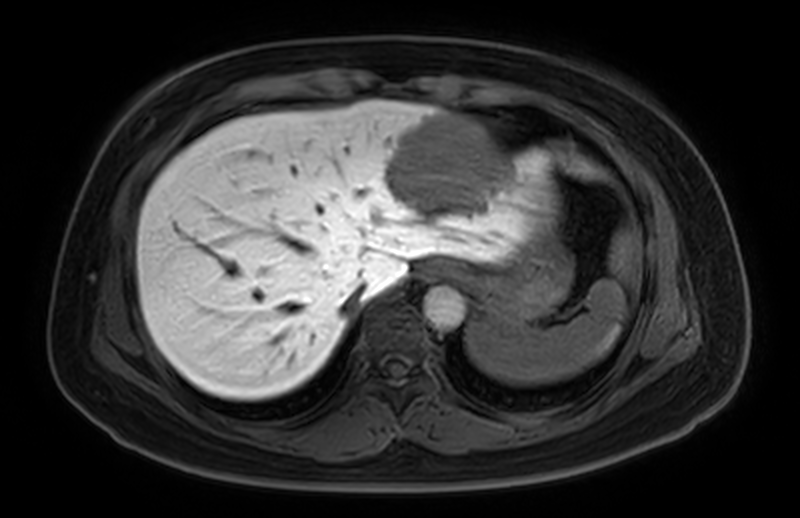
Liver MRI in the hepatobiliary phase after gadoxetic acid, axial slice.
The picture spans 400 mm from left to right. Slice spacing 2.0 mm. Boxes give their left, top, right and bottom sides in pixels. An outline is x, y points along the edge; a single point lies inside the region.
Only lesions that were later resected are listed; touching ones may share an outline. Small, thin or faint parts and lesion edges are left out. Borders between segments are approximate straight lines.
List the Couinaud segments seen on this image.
Segments I, II, IV, VII and VIII.
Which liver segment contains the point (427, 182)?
Segment II (left lateral section, superior).
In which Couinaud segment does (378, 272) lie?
Segment I (caudate lobe).
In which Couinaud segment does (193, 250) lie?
Segment VIII (right anterior section, superior).
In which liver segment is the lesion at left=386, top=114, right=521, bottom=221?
Segment II.
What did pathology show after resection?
Hepatocellular adenoma.